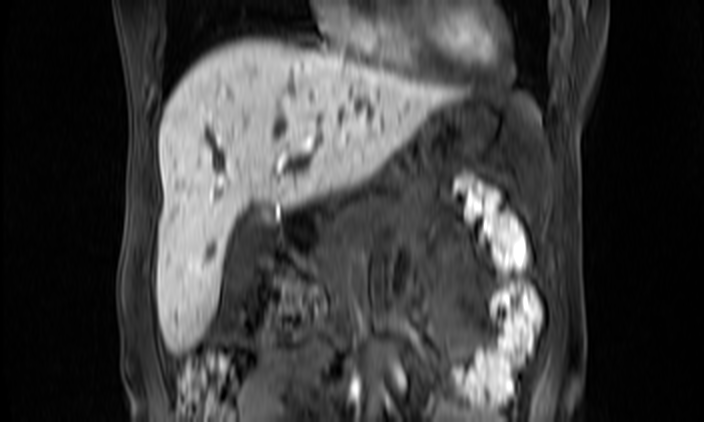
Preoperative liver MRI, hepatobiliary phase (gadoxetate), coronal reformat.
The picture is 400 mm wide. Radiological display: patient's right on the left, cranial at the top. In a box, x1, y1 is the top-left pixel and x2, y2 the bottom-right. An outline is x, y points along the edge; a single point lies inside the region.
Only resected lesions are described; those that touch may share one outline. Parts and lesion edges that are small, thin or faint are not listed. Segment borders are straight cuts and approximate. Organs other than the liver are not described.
Segment II (left lateral section, superior) is seen at outline 343,63 397,69 399,74 412,74 418,84 454,84 467,93 455,104 441,104 390,157 316,157 338,104. Segment III (left lateral section, inferior) occupies x1=312 y1=158 x2=385 y2=194. Segment IV (left medial section) occupies outline 287,47 304,47 307,53 322,53 343,62 337,104 325,127 321,151 311,164 309,199 294,210 274,210 284,162 284,91 280,85 286,72. Segment V (right anterior section, inferior): x1=156 y1=185 x2=277 y2=352. Segment VIII (right anterior section, superior) lies at x1=158 y1=37 x2=295 y2=184.
This slice passes through no resected lesion.